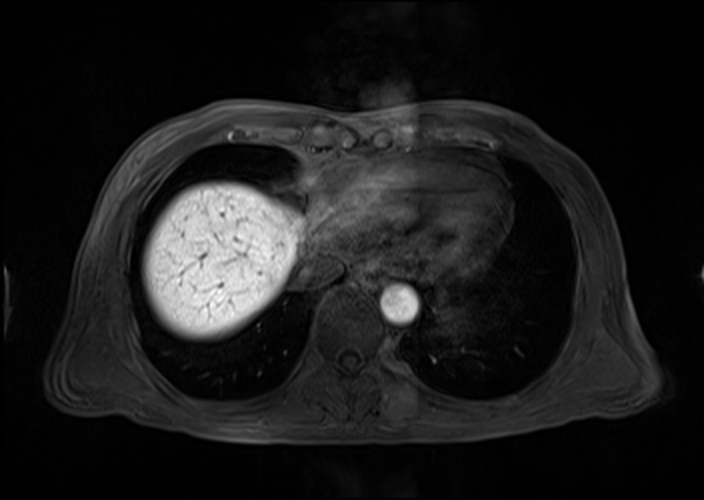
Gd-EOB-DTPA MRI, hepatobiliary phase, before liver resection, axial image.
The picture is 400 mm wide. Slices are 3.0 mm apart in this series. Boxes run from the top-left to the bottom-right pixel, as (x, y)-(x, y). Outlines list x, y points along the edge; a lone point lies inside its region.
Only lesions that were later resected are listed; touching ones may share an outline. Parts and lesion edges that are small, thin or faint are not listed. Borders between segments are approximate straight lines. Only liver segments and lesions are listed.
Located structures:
- Segment IV: outline (204, 184) (249, 186) (275, 198) (299, 222) (301, 239) (295, 246) (295, 253) (290, 253) (194, 189)
- Segment VII: outline (240, 288) (281, 288) (281, 291) (253, 315) (213, 335) (176, 333) (158, 317) (146, 295)
- Segment VIII: outline (188, 188) (193, 188) (293, 254) (295, 259) (281, 287) (146, 293) (142, 262) (150, 232) (166, 208)